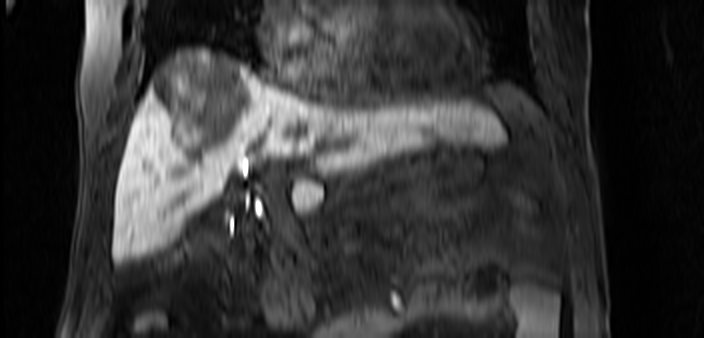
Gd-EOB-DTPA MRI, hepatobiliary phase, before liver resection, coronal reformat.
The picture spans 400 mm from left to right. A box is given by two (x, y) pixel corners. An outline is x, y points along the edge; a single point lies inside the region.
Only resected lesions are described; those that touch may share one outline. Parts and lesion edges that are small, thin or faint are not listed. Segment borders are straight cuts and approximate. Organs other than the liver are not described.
{"segment I": "(307, 195)", "segment II": "(337, 138)", "segment IV": "(284, 122)", "segment V": "(150, 214)", "segment VIII": "(200, 119)", "lesion": "(152, 48)-(255, 157); located in segment VIII; measuring 65 mm on this slice; hypointense relative to the liver"}